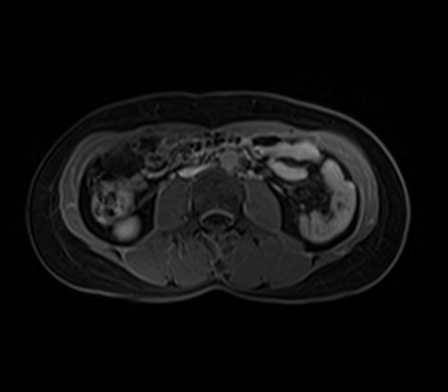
Preoperative liver MRI, hepatobiliary phase (gadoxetate), axial image.
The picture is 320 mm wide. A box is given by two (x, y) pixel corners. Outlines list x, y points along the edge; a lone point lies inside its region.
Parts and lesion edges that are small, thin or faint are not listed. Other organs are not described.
The right paraspinal muscle group occupies (122, 232)-(209, 287). The left paraspinal muscle group occupies (228, 236)-(311, 287).